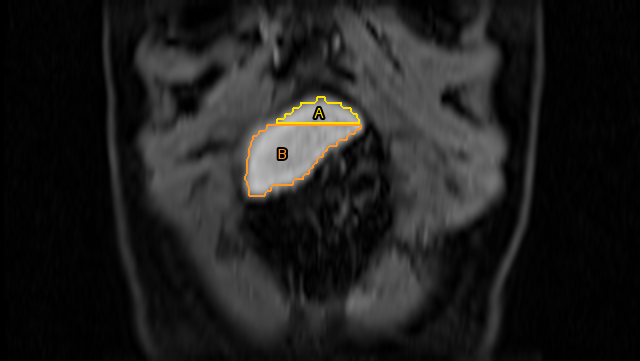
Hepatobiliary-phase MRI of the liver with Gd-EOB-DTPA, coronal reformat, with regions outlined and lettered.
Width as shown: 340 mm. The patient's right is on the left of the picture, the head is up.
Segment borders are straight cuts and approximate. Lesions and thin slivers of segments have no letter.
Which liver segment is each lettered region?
A: segment II
B: segment III